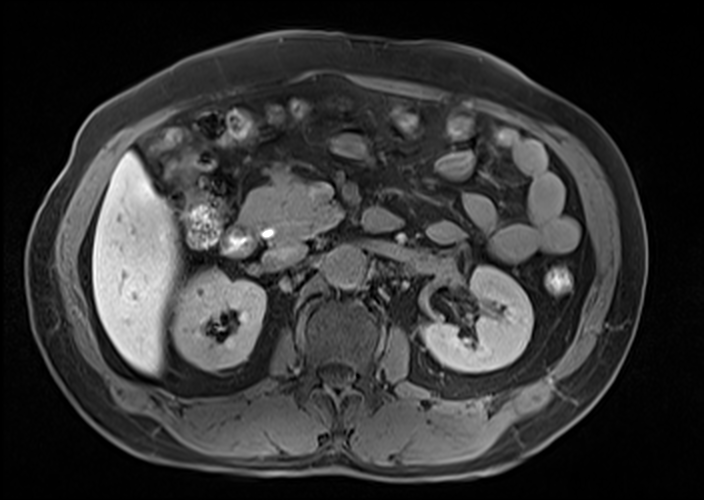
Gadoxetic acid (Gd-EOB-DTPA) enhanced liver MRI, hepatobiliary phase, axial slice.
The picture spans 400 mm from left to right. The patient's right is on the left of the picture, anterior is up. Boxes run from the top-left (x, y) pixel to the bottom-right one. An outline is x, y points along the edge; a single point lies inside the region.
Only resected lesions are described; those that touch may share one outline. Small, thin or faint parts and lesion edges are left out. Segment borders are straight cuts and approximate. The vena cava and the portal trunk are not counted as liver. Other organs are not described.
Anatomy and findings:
- Liver: (94, 150) to (173, 373)
- Right paraspinal muscle group: (182, 398) to (331, 455)
- Left paraspinal muscle group: (346, 404) to (491, 463)